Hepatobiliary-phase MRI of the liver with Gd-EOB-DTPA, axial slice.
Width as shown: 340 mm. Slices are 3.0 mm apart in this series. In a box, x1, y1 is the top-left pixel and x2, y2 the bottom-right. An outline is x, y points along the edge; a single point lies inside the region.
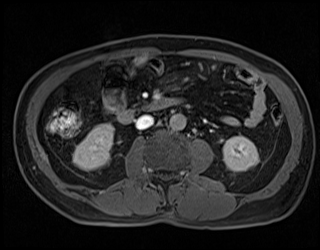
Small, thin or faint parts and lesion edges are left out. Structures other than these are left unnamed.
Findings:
- Right paraspinal muscle group: x1=94 y1=187 x2=160 y2=216
- Left paraspinal muscle group: x1=169 y1=185 x2=235 y2=219